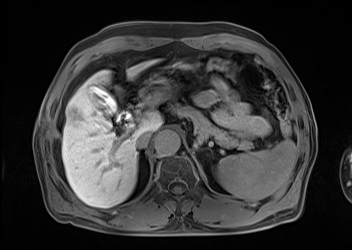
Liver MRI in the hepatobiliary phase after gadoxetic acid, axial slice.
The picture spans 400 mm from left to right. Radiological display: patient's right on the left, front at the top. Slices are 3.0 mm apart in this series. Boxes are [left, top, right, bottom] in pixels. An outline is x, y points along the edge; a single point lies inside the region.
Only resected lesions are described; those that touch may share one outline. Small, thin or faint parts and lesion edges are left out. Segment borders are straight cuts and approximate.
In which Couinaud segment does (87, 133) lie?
Segment V.
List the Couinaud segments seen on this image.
Segments I, III, IV, V and VI.
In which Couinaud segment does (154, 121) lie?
Segment I.
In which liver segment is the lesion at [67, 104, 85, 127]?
Segment V.
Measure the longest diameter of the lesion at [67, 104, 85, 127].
About 28 mm.
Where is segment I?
Outline 151,113 157,113 160,116 162,120 161,124 155,130 148,130 141,133 138,136 136,136 135,132 140,127 143,122 148,118.
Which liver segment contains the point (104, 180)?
Segment VI.